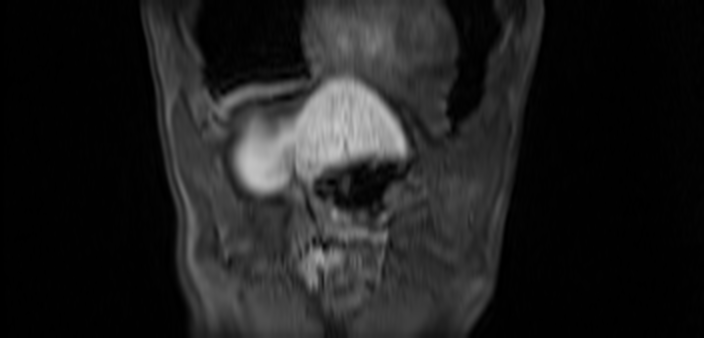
Preoperative liver MRI, hepatobiliary phase (gadoxetate), coronal reformatted image.
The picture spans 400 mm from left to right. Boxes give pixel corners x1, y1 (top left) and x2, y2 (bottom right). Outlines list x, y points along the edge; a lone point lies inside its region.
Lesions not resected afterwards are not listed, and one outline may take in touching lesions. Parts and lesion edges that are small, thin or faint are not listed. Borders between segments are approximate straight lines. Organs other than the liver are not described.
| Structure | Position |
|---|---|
| segment 2 | outline 353,79 360,79 363,85 369,85 383,100 388,100 399,120 318,120 329,106 338,106 341,100 348,98 |
| segment 3 | x1=296 y1=121 x2=409 y2=184 |
| segment 4 | outline 331,74 351,80 347,98 329,105 313,122 311,146 295,149 293,178 270,189 247,189 232,157 242,146 236,141 240,122 293,121 298,114 294,107 304,106 |
No resected lesion lies on this slice.